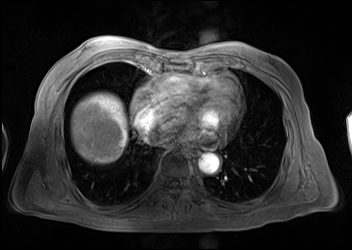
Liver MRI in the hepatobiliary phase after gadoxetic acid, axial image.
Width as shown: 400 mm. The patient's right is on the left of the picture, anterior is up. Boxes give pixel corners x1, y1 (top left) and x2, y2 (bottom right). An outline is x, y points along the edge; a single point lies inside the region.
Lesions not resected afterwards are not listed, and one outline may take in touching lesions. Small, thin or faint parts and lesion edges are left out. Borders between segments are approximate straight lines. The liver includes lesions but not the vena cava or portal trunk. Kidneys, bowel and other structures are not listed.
The liver lies at outline 93,94 111,95 116,98 124,108 126,141 118,157 107,163 96,163 83,156 77,150 70,136 70,117 72,112 82,99. Focal liver lesion: outline 93,102 100,103 114,115 123,132 122,140 119,143 121,148 120,151 109,158 97,158 83,153 75,145 72,137 71,120 75,109 78,106 88,105, located in Couinaud segment VIII, measuring 71 mm on this slice, hypointense to the surrounding liver.